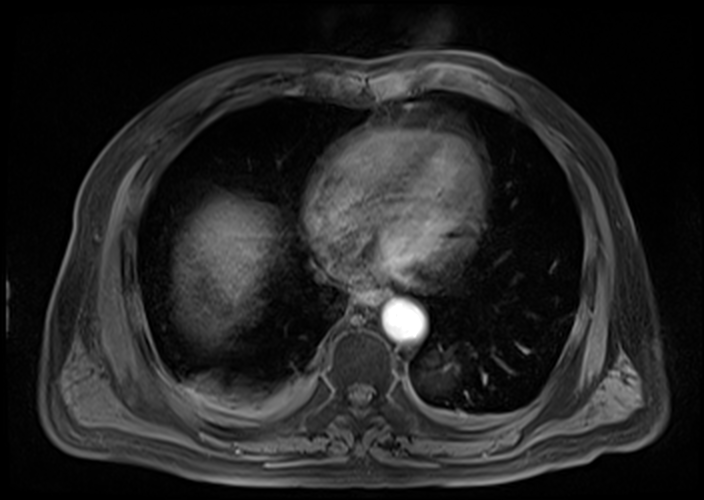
Gd-EOB-DTPA MRI, hepatobiliary phase, before liver resection, axial slice.
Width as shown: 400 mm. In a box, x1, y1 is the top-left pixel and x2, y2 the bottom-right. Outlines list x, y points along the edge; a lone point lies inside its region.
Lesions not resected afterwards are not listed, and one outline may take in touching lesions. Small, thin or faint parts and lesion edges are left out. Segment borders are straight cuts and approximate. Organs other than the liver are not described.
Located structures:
- Segment VIII: outline 214,206 237,208 259,222 263,239 251,273 230,273 214,265 202,253 196,241 196,226 202,214
No resected lesion lies on this slice.